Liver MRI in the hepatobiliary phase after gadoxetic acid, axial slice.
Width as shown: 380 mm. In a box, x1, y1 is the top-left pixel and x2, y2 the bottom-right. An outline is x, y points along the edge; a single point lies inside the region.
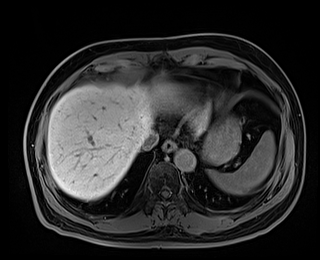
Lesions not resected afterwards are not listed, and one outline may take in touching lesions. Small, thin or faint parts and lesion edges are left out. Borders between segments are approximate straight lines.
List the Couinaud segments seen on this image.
Segments II, IV, VII and VIII.
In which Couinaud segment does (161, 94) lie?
Segment II.
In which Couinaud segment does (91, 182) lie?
Segment VII.
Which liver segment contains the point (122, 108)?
Segment IV.
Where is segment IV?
Outline 107,84 119,84 126,87 134,85 140,86 148,124 147,135 142,141 109,127 59,101 68,92 75,88 85,85 101,86.